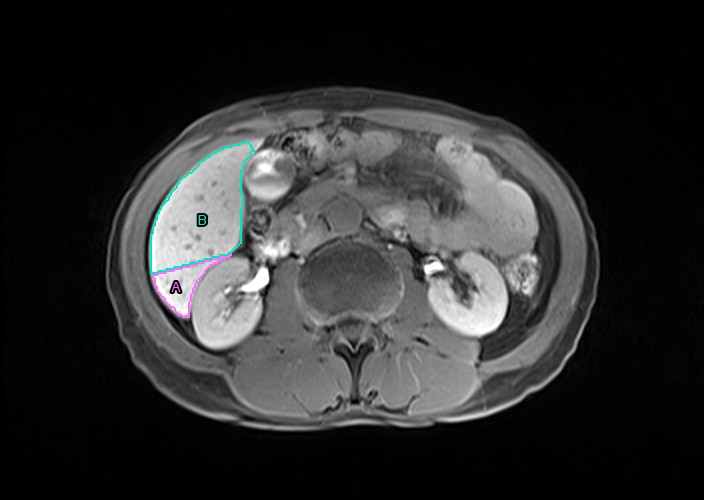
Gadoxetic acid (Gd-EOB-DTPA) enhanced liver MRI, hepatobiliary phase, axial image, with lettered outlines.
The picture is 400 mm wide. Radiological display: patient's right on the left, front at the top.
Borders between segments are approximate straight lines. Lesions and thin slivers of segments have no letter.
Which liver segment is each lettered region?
A: segment VI
B: segment V